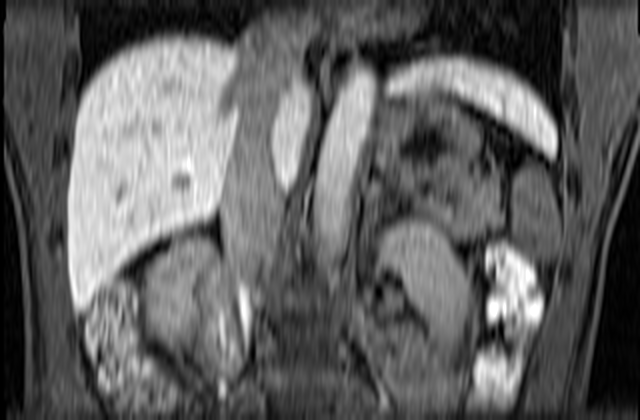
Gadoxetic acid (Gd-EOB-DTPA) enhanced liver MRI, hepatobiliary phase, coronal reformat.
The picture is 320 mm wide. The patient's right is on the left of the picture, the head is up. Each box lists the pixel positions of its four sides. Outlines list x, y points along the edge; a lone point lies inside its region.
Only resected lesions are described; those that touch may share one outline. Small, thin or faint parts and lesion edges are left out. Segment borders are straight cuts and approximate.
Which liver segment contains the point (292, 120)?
Segment I.
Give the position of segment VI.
Outline (70, 182) (221, 182) (221, 194) (208, 216) (193, 216) (190, 223) (175, 223) (172, 230) (159, 230) (156, 237) (139, 244) (122, 265) (115, 267) (111, 278) (95, 288) (84, 307) (75, 307) (68, 271).
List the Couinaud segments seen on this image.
Segments I, II, VI and VII.
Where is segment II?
Outline (454, 57) (516, 77) (539, 99) (555, 139) (529, 139) (486, 104) (443, 90) (440, 83) (434, 90) (388, 89) (390, 78) (413, 63) (452, 63).